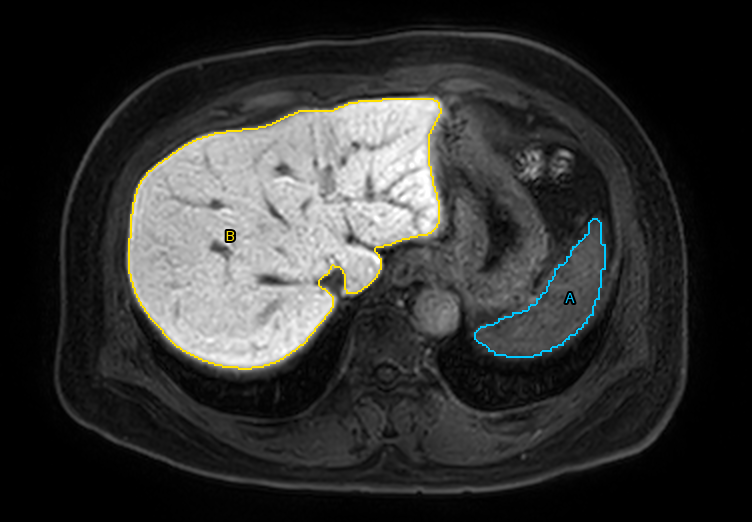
Gd-EOB-DTPA MRI, hepatobiliary phase, before liver resection, axial slice, with regions outlined and lettered.
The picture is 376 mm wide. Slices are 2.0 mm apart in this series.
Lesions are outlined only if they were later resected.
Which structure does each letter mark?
A: spleen
B: liver